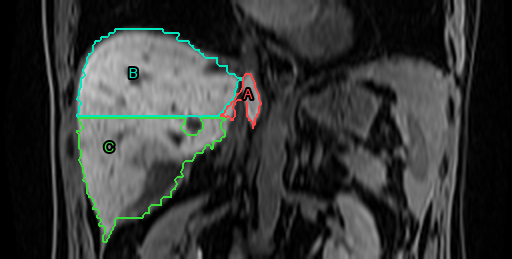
Liver MRI in the hepatobiliary phase after gadoxetic acid, coronal reconstruction from the axial series, with regions outlined and lettered.
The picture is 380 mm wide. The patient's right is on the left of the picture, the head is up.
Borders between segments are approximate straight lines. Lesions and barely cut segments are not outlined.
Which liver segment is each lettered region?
A: segment 1
B: segment 8
C: segment 5